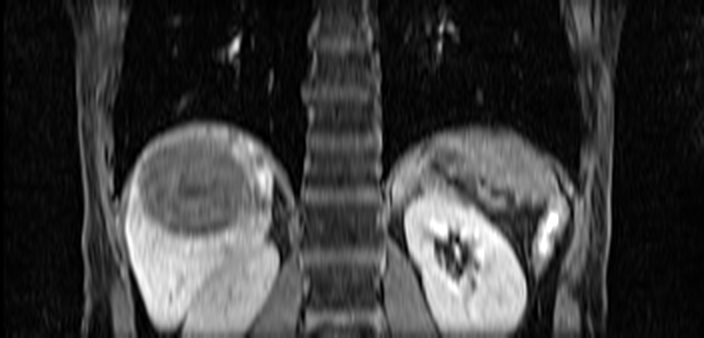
Liver MRI in the hepatobiliary phase after gadoxetic acid, coronal reformat.
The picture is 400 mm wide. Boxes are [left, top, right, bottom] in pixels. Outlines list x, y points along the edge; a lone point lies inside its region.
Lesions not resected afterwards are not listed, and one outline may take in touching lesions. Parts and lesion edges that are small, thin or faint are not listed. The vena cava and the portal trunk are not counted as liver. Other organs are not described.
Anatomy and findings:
- Liver: outline 179,127 228,127 231,132 250,137 253,143 263,143 261,151 269,154 271,165 271,220 265,228 265,246 259,247 257,252 243,252 240,258 229,258 226,263 213,268 191,297 177,326 167,337 162,337 136,278 126,236 126,217 132,180 142,154 157,137 166,137
- Spleen: outline 455,132 494,132 497,137 516,137 551,170 551,178 555,180 553,188 545,189 543,194 499,189 476,163 465,163 458,152 446,151 448,138
- Lesion: outline 161,137 240,137 243,143 263,143 257,151 268,153 271,165 257,170 269,175 259,191 265,204 247,205 218,237 163,231 144,215 138,188 142,159; longest diameter 78 mm here; hypointense relative to the liver